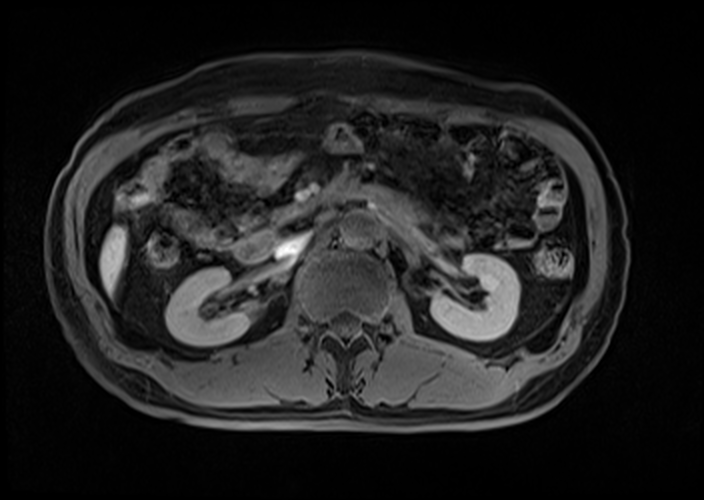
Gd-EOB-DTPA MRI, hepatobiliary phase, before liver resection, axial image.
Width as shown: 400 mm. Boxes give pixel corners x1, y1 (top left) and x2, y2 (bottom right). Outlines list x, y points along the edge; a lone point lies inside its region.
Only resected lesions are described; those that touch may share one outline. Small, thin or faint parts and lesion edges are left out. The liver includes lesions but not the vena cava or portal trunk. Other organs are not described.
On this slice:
- Liver: x1=98 y1=224 x2=129 y2=297
- Right back muscle group (paraspinal): x1=174 y1=344 x2=339 y2=405
- Left back muscle group (paraspinal): x1=356 y1=344 x2=511 y2=407